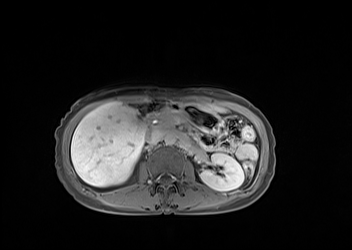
Gd-EOB-DTPA MRI, hepatobiliary phase, before liver resection, transverse slice.
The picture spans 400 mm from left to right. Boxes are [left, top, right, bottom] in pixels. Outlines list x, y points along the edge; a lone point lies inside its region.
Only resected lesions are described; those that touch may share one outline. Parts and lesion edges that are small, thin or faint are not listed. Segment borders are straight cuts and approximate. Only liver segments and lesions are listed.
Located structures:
- S3: (212, 108)
- S5: outline 112,102 121,102 123,106 133,108 135,110 135,118 141,120 145,124 143,144 139,152 75,131 84,116 98,107
- S6: outline 75,132 138,152 139,154 136,163 131,170 129,176 119,184 106,186 94,186 82,179 75,169 71,156 71,140
No resected lesion lies on this slice.